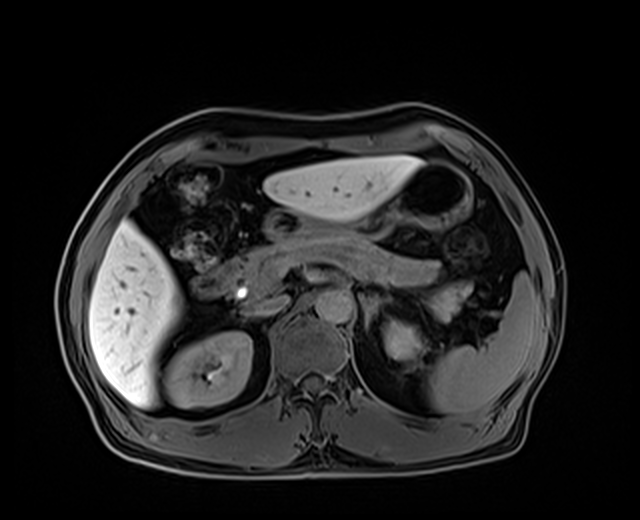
Preoperative liver MRI, hepatobiliary phase (gadoxetate), transverse slice.
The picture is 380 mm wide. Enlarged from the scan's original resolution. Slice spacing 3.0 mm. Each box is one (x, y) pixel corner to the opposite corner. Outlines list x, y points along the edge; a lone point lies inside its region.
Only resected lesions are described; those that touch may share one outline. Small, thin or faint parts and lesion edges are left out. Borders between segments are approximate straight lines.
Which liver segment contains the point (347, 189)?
Segment 3.
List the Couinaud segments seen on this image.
Segments 3, 5 and 6.
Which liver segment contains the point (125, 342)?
Segment 6.
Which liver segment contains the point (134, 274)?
Segment 5.